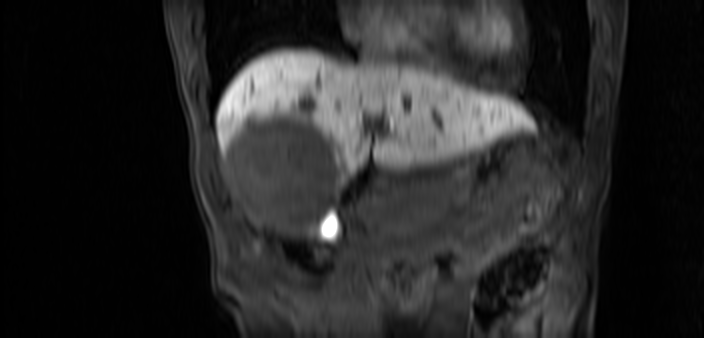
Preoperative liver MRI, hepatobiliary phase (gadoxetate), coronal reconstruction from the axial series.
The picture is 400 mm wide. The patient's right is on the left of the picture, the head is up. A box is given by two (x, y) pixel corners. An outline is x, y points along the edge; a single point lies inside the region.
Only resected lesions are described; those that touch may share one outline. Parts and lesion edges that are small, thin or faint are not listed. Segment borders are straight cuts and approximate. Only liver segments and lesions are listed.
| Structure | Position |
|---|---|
| Couinaud segment II | outline (428, 69) (434, 69) (437, 74) (450, 74) (461, 85) (471, 85) (473, 90) (484, 90) (487, 95) (506, 95) (531, 117) (535, 126) (405, 126) (404, 122) (410, 120) (416, 107) (428, 98) |
| Couinaud segment III | outline (403, 126) (519, 127) (519, 130) (505, 131) (502, 136) (495, 136) (492, 142) (486, 142) (484, 147) (459, 152) (457, 157) (441, 157) (438, 163) (425, 163) (422, 168) (379, 168) (374, 162) (376, 154) |
| Couinaud segment IV | outline (288, 48) (335, 63) (427, 69) (427, 98) (375, 157) (376, 138) (390, 136) (390, 122) (386, 115) (363, 122) (371, 133) (367, 157) (339, 191) (337, 215) (307, 226) (306, 237) (288, 231) |
| Couinaud segment V | outline (220, 127) (287, 127) (287, 231) (263, 231) (254, 225) (248, 207) (238, 204) (236, 191) (228, 188) (226, 175) (220, 167) (224, 162) |
| Couinaud segment VIII | outline (284, 48) (287, 48) (287, 126) (219, 126) (218, 112) (226, 91) (242, 70) (265, 53) (282, 53) |
| liver lesion | outline (291, 111) (319, 112) (319, 130) (339, 138) (331, 146) (351, 175) (335, 186) (335, 204) (305, 228) (306, 237) (259, 226) (220, 167) (226, 143) (245, 121) (275, 121); located in Couinaud segments IV and V; measuring 74 mm on this slice; hypointense relative to the liver |